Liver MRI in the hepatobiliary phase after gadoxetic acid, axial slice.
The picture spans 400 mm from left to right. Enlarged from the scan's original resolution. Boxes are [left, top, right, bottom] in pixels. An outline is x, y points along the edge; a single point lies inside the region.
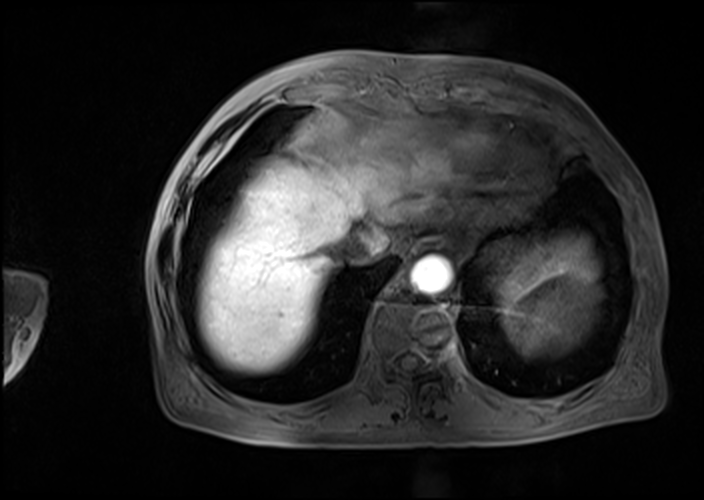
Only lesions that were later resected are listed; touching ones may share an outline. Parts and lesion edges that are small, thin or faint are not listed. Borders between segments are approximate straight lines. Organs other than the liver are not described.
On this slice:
- Segment I: outline 374,228 379,228 387,236 387,245 379,253 370,255 370,250 364,241 364,236
- Segment II: outline 356,160 381,160 409,178 409,187 399,200 399,215 395,221 388,223 375,215 360,217 348,167
- Segment IV: outline 280,164 320,168 339,168 347,164 359,219 352,221 340,237 258,181 260,174
- Segment VII: outline 312,254 325,254 331,263 317,290 309,333 289,359 267,371 248,371 236,369 216,357 206,345 198,323 204,266
- Segment VIII: outline 256,180 341,239 334,241 327,253 204,265 212,244 230,225 242,196
No resected lesion lies on this slice.